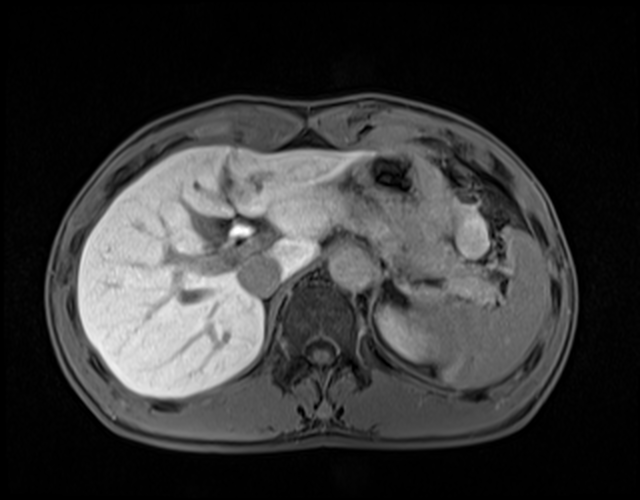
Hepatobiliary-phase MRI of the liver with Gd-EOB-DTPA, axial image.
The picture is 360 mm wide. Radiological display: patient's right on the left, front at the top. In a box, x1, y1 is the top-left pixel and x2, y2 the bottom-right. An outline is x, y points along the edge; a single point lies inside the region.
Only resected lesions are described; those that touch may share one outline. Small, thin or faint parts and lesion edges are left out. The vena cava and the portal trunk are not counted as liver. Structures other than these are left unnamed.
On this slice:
- Liver: x1=74 y1=146 x2=375 y2=399
- Spleen: outline 506,226 533,240 547,280 547,305 533,343 515,367 483,385 454,385 442,372 458,359 460,342 416,309 416,294 422,288 439,286 460,306 497,314 512,285 512,266 502,235
- Liver lesion: x1=130 y1=218 x2=145 y2=233; longest diameter 9 mm here